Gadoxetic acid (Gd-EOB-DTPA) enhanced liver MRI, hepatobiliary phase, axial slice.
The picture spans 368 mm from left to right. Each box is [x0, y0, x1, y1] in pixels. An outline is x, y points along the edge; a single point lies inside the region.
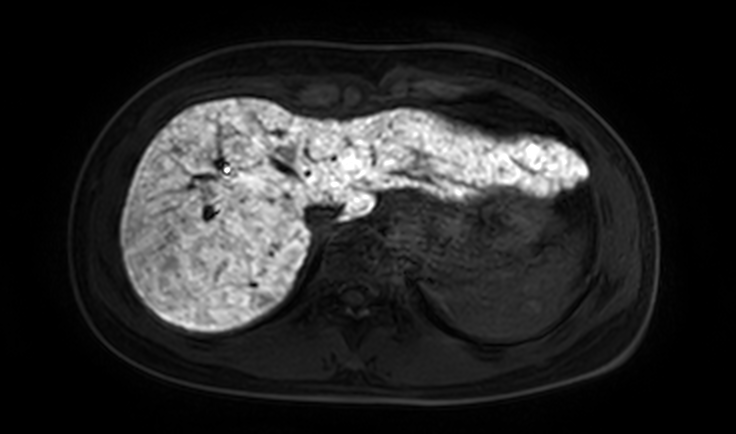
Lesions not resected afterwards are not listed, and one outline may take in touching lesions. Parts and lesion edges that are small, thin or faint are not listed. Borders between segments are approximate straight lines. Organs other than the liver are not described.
Segment I: (357, 201). Segment II lies at (406, 147). Segment IV lies at (305, 147). Segment VII lies at (224, 288). Segment VIII lies at (203, 185).
No lesion that was later resected is cut by this slice.